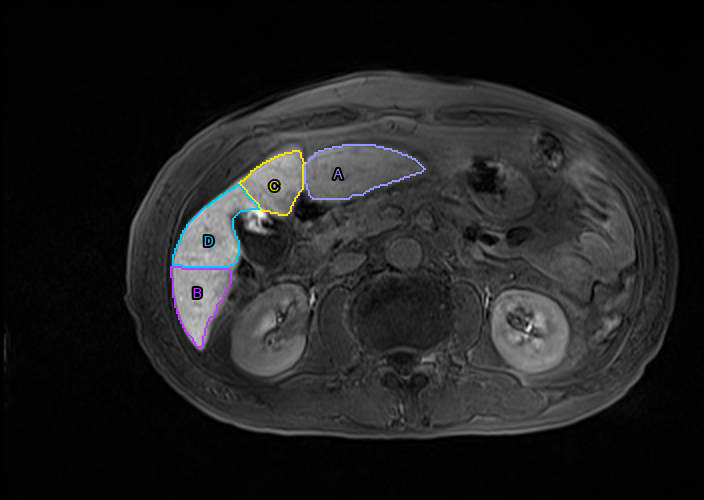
Liver MRI in the hepatobiliary phase after gadoxetic acid, axial image, with lettered outlines.
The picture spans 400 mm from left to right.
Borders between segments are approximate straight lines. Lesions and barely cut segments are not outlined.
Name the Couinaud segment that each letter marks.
A: S3
B: S6
C: S4
D: S5